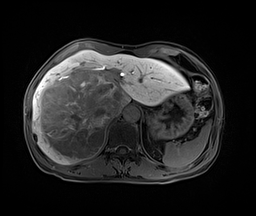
Liver MRI in the hepatobiliary phase after gadoxetic acid, axial slice.
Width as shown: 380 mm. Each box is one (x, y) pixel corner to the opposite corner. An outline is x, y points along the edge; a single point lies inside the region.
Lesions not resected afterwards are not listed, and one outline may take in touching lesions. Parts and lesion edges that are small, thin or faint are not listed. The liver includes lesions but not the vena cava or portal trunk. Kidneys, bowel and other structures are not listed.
Liver: (32, 50) to (190, 164). Spleen: outline 209,120 211,121 211,124 208,133 208,138 203,149 193,160 178,166 166,165 163,162 164,150 167,143 175,146 180,146 188,143 189,141 193,140 200,134 203,127 207,124. The hepatic lesion lies at (40, 71) to (121, 159), longest diameter 136 mm here, darker than the surrounding parenchyma.